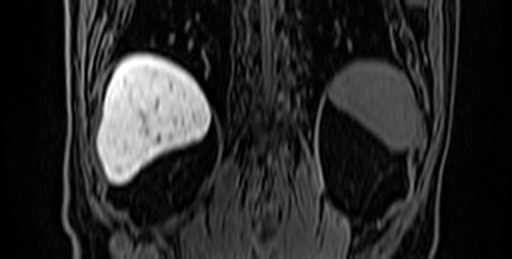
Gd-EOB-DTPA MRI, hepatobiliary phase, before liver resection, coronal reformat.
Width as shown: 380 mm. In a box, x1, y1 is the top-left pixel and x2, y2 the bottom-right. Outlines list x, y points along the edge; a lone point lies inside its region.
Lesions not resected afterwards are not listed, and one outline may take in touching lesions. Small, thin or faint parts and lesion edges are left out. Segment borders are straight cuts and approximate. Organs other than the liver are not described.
Segment VI: (126, 141). Segment VII lies at (143, 84).